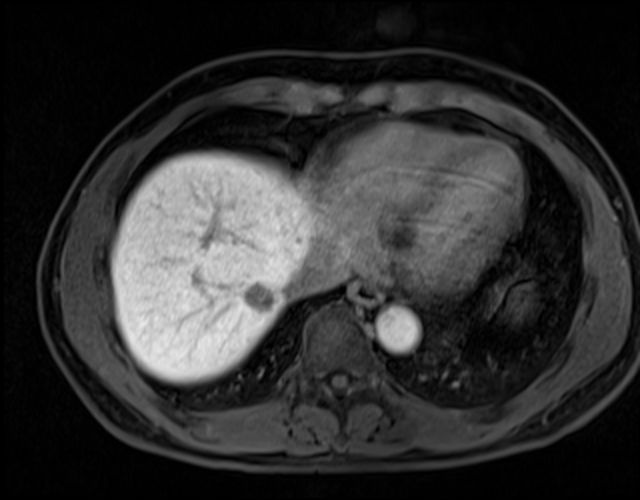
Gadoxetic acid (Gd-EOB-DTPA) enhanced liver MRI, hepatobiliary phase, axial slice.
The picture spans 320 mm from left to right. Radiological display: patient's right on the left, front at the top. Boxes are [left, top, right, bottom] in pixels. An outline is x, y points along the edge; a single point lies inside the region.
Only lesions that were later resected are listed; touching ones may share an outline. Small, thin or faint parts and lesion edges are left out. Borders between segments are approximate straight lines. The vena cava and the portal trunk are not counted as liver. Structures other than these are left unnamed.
The liver occupies [110, 152, 309, 379]. The focal liver lesion lies at [244, 282, 275, 313], in S7, 17 mm across on this slice, darker than the surrounding parenchyma.